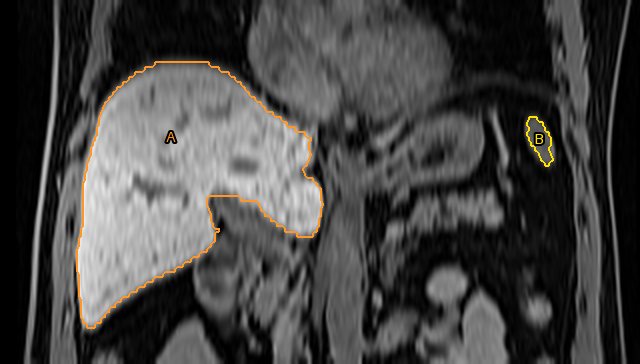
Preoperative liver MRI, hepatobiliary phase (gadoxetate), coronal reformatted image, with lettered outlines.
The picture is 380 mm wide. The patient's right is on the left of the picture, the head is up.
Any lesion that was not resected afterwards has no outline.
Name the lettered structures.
A: liver
B: spleen